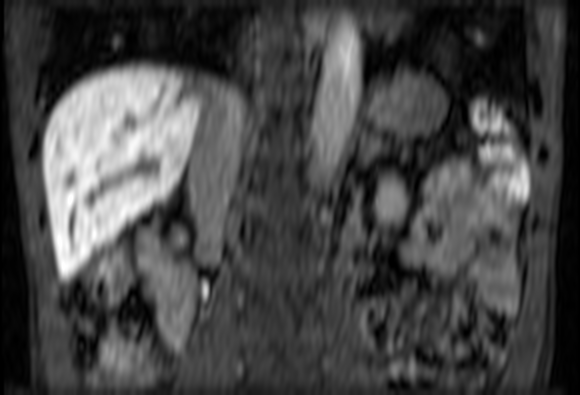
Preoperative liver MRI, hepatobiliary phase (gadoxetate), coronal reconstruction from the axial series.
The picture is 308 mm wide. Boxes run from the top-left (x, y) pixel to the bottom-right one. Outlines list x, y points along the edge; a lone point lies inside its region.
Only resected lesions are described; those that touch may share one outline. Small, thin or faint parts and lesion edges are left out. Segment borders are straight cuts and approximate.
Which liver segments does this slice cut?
Couinaud segments V, VI and VIII.
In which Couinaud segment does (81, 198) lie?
Couinaud segment V.
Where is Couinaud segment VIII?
Outline 113,66 172,66 175,72 190,72 193,79 203,80 199,116 182,164 44,164 46,126 60,100 73,86 78,86 81,79 88,79 91,72 110,72.